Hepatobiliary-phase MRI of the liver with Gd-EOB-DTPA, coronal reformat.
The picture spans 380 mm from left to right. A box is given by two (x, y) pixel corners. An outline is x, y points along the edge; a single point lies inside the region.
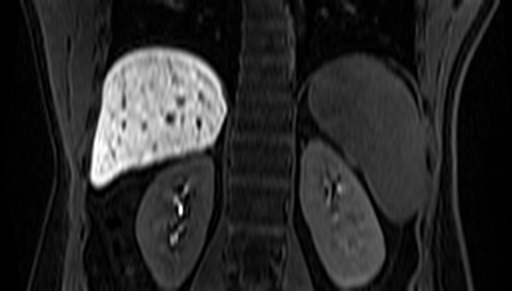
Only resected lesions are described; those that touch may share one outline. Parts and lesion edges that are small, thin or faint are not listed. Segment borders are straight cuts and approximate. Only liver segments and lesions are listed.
S6: outline (102, 105) (224, 105) (225, 111) (211, 144) (204, 149) (192, 149) (178, 157) (162, 157) (148, 165) (132, 165) (130, 169) (116, 173) (104, 185) (95, 185) (90, 174). S7 is seen at outline (136, 49) (179, 49) (181, 53) (197, 57) (203, 65) (207, 65) (211, 75) (219, 82) (223, 104) (102, 104) (104, 82) (110, 69) (122, 57) (134, 53).
No resected lesion lies on this slice.